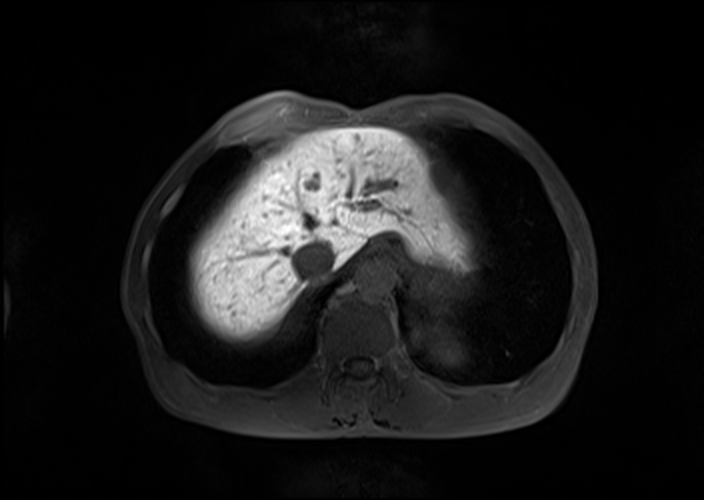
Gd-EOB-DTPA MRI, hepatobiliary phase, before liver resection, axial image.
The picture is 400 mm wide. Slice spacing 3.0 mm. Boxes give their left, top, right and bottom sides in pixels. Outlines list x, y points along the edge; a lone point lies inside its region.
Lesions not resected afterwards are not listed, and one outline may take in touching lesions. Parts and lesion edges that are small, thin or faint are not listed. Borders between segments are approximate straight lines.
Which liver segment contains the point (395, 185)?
Segment II.
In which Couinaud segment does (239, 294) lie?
Segment VII.
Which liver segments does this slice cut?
Segments I, II, IV, VII and VIII.
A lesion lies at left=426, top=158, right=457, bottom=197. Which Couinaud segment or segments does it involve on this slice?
Segment II.
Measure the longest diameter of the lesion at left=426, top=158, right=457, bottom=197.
About 23 mm.
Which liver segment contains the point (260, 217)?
Segment VIII.